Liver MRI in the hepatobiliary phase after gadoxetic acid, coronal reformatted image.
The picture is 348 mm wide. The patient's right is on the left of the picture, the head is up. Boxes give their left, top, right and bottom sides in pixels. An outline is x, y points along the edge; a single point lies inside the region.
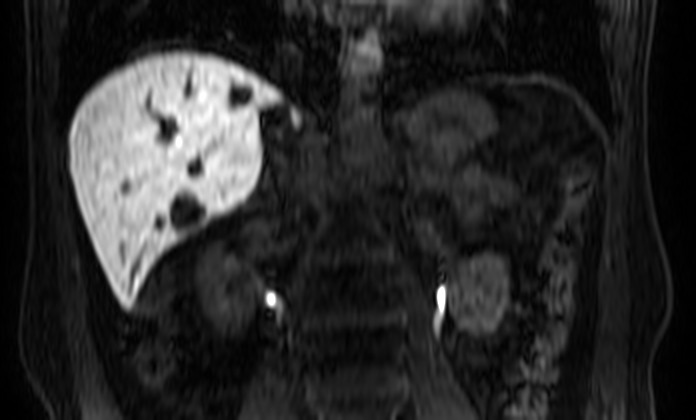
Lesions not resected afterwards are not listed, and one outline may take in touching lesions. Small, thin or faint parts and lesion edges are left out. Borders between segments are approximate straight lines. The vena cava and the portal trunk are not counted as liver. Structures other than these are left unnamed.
{"liver": "left=70, top=48, right=281, bottom=311"}
No resected lesion lies on this slice.